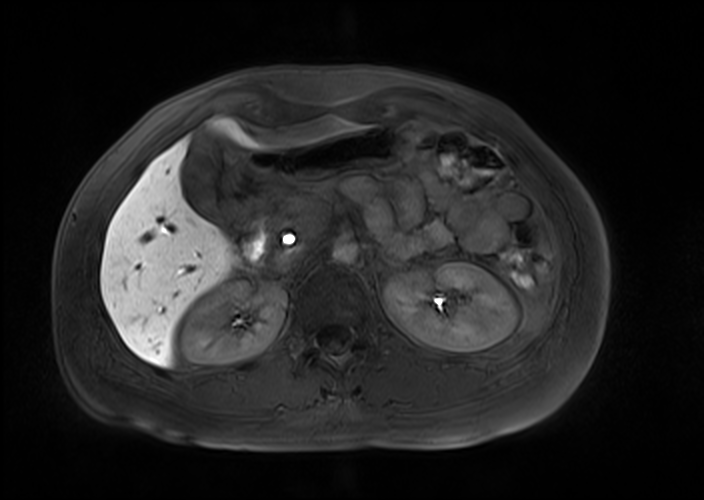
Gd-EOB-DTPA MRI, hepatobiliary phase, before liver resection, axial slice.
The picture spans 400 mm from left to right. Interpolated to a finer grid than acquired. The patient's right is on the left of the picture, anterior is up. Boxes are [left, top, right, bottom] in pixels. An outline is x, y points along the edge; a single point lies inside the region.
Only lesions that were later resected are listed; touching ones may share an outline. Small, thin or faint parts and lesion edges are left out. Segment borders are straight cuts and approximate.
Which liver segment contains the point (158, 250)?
Segment 5.
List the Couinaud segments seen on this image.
Segments 3, 5 and 6.